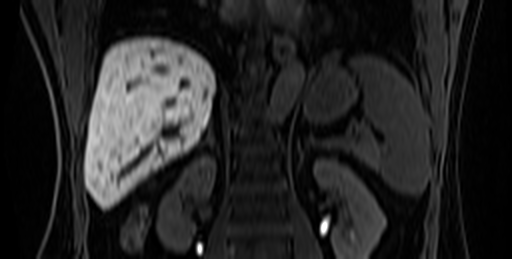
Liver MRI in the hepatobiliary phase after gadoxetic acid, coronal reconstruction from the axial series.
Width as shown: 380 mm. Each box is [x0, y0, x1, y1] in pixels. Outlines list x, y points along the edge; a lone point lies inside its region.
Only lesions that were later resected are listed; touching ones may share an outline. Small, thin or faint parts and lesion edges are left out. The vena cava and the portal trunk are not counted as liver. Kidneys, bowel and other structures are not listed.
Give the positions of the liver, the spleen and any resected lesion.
The liver lies at [84, 36, 215, 209]. The spleen is seen at outline 352,57 383,57 385,63 397,69 411,86 417,104 423,110 429,172 419,193 400,193 384,172 388,148 386,134 368,108 368,82 357,68 352,67 356,63.
No lesion that was later resected is cut by this slice.